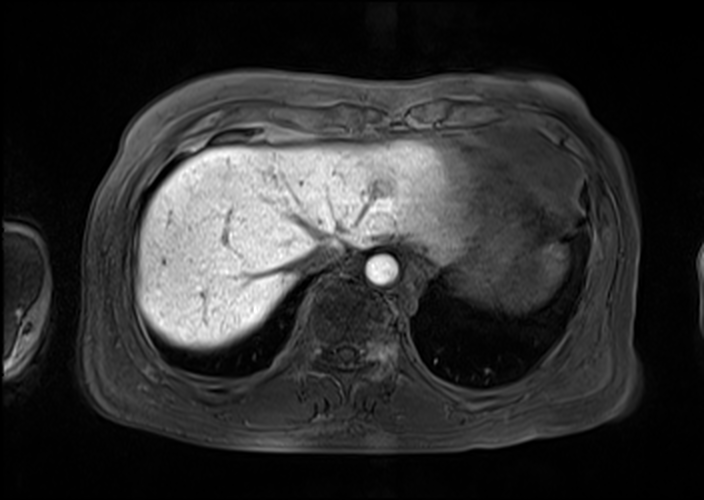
Gd-EOB-DTPA MRI, hepatobiliary phase, before liver resection, axial image.
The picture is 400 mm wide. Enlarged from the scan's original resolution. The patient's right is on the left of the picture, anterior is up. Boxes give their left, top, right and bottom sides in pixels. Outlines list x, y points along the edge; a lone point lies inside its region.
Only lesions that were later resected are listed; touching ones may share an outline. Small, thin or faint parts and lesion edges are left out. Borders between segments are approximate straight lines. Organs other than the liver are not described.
Segment II (left lateral section, superior) lies at (408, 189). Segment IV (left medial section) lies at (300, 179). Segment VII (right posterior section, superior) lies at (205, 310). Segment VIII (right anterior section, superior) lies at (210, 217).